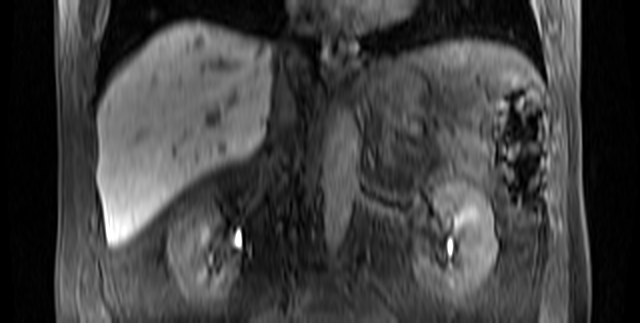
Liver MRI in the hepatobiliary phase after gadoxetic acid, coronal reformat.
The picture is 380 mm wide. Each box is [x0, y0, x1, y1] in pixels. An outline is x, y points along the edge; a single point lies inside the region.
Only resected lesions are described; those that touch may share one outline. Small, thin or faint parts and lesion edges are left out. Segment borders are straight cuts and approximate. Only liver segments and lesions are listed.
Couinaud segment VI lies at [98, 101, 267, 246]. Couinaud segment VII: [104, 20, 271, 100].
No lesion that was later resected is cut by this slice.